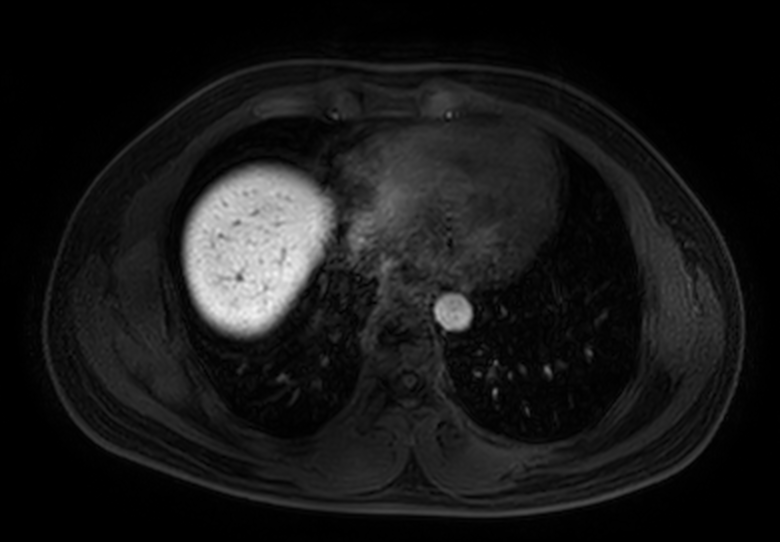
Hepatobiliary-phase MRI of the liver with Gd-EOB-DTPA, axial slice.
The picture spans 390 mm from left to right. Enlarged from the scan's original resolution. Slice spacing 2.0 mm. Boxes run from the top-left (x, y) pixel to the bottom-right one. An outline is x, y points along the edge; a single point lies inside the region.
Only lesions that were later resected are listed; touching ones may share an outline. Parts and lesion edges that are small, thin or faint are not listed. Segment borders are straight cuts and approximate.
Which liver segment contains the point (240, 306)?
Segment 7.
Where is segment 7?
Outline 312,262 317,263 277,317 259,331 247,335 224,333 210,325 194,305 190,286.
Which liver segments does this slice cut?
Segments 4, 7 and 8.